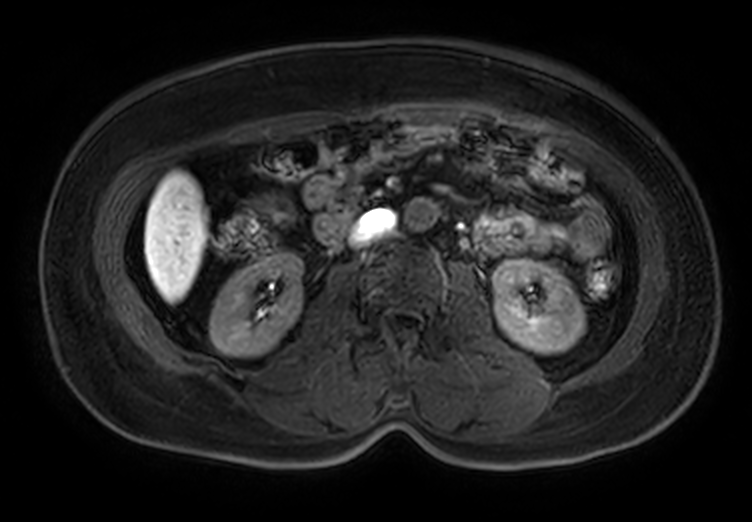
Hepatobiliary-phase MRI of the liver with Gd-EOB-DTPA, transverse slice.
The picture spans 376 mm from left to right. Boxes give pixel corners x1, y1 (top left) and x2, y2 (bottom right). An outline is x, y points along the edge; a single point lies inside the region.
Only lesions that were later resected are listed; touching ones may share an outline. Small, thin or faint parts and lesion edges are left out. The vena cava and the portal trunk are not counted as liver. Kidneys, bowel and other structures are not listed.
Liver: outline 172,174 189,176 199,190 203,245 189,287 181,297 170,301 158,289 148,265 146,222 156,192. Right paraspinal musculature: outline 346,352 350,360 354,356 379,358 387,374 387,385 375,400 375,415 361,427 344,429 322,419 325,429 319,433 294,431 266,417 246,395 248,382 256,376 313,368 341,358. The left paraspinal musculature occupies outline 452,352 479,358 492,370 517,370 539,380 545,388 547,403 525,423 505,429 474,431 475,417 455,427 430,419 420,407 412,372 418,364 432,358 439,360.